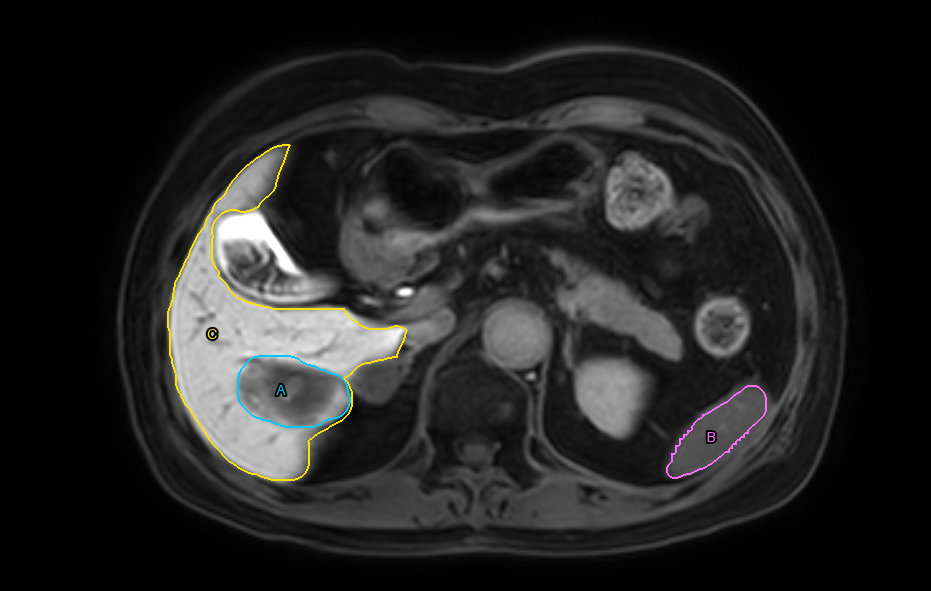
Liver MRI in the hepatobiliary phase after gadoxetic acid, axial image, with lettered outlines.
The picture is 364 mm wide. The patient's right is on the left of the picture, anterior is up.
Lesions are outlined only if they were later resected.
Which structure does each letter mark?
A: lesion (later resected)
B: spleen
C: liver